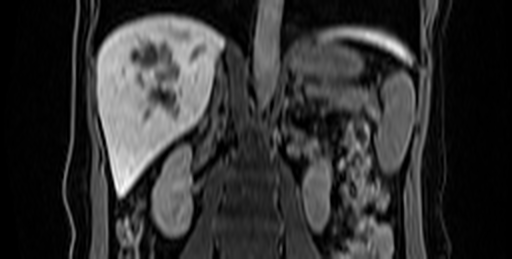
Preoperative liver MRI, hepatobiliary phase (gadoxetate), coronal reconstruction from the axial series.
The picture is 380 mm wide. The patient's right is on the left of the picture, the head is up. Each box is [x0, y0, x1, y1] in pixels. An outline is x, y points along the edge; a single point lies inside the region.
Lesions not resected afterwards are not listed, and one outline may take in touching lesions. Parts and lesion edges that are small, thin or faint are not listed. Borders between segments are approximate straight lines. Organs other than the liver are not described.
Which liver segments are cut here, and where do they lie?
Segment 2: outline 347,24 352,24 354,28 376,28 378,32 386,32 401,47 383,48 381,44 373,44 370,39 354,39 352,35 339,35 337,39 320,39 322,33 327,32 329,28 345,28. Segment 6 occupies [98, 73, 213, 193]. Segment 7 occupies [98, 16, 221, 72]. The focal liver lesion occupies [130, 40, 181, 108], lying in segments 6 and 7, measuring 59 mm on this slice, darker than the surrounding parenchyma.